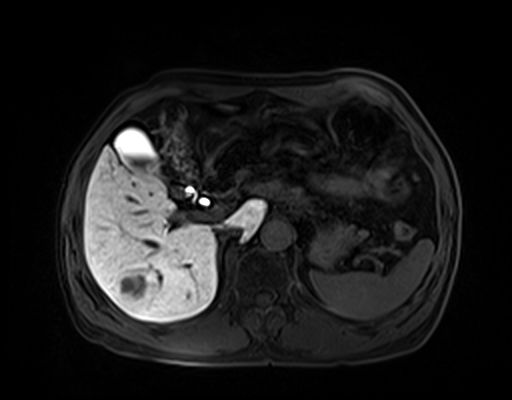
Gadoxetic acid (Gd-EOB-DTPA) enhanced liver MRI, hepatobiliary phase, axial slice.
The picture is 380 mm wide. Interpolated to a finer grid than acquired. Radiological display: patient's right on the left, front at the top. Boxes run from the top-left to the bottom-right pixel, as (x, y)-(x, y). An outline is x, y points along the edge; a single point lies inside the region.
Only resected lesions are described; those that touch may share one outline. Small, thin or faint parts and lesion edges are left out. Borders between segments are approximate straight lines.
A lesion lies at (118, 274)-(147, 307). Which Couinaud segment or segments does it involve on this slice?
Segment VI.
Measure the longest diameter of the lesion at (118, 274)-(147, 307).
About 26 mm.
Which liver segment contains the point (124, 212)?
Segment V (right anterior section, inferior).
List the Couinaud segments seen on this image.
Segments I, V and VI.